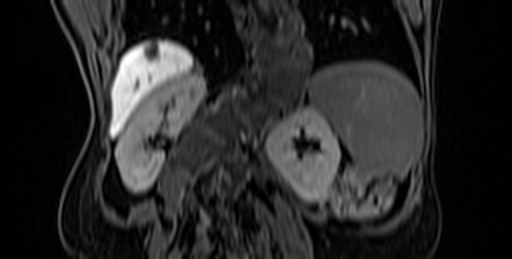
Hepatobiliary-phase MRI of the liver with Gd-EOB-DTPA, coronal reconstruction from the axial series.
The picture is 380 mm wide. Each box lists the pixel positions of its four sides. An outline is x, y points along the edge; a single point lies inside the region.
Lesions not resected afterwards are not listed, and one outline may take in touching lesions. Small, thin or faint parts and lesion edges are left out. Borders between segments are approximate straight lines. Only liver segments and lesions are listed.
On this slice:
- Segment VI: (121, 110)
- Segment VII: (156, 61)
- Hepatic lesion: left=144, top=40, right=159, bottom=60; in segment VII; measuring 15 mm on this slice; hypointense relative to the liver